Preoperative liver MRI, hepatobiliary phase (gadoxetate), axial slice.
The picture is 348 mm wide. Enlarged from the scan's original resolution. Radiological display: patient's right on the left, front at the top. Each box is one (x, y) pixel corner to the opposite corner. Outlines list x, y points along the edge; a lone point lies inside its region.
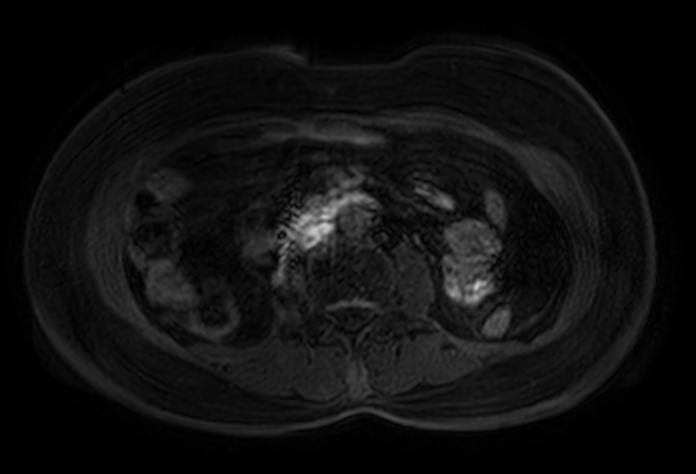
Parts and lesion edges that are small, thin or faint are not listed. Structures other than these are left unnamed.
The right paraspinal muscle group (erector spinae) is seen at (226, 340) to (343, 399). Left paraspinal muscle group (erector spinae): (366, 332) to (467, 391).